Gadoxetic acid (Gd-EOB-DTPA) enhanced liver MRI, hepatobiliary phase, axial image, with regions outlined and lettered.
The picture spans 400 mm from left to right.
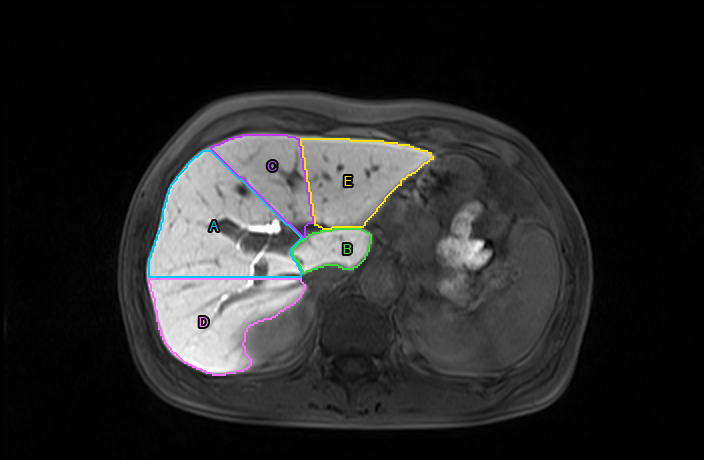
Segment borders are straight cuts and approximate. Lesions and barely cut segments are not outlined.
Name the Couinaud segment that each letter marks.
A: Couinaud segment VIII
B: Couinaud segment I
C: Couinaud segment IV
D: Couinaud segment VII
E: Couinaud segment III